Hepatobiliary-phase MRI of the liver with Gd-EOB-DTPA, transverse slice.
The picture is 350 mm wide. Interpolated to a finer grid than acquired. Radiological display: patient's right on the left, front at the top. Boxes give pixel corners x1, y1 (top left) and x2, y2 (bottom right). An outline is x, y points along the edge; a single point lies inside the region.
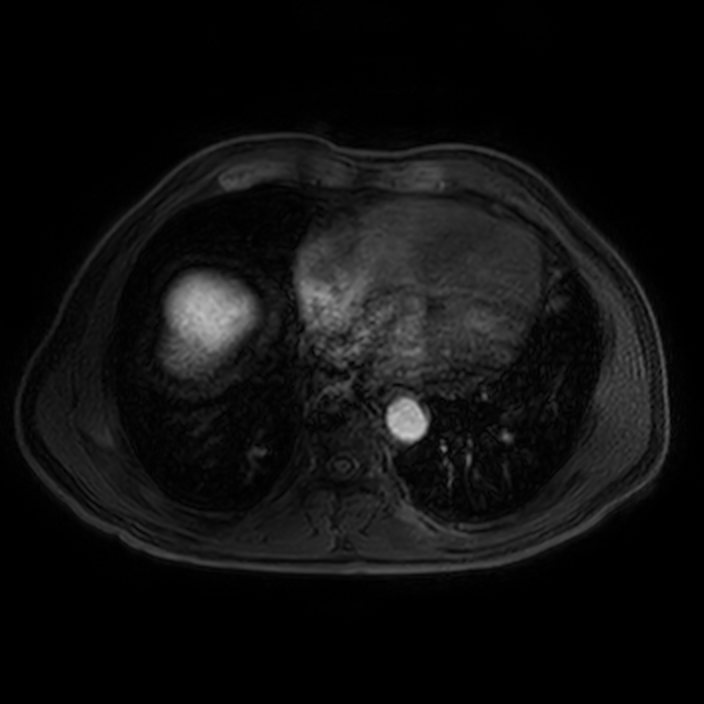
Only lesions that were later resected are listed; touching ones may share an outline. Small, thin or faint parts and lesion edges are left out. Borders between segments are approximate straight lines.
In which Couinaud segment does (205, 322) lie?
Segment VIII (right anterior section, superior).
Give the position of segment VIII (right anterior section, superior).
Outline 192,276 199,276 218,292 245,306 251,319 245,331 219,355 199,365 178,365 168,353 172,333 168,300 176,286.
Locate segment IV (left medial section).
Outline 200,276 219,278 235,284 247,296 249,309 212,287.
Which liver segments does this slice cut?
Segments IV and VIII.